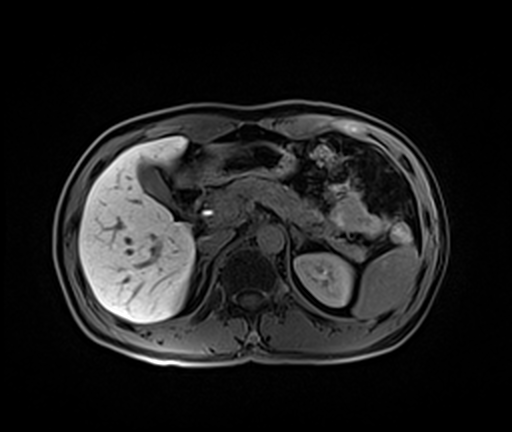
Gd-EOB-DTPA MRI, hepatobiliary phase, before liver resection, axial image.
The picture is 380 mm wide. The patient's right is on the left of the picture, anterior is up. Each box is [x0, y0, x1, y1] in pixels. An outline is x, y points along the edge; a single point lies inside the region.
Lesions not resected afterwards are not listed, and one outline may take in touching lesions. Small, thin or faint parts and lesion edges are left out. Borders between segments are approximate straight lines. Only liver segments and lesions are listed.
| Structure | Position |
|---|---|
| segment IV (left medial section) | [122, 136, 185, 165] |
| segment V (right anterior section, inferior) | [80, 156, 193, 247] |
| segment VI (right posterior section, inferior) | [80, 248, 193, 323] |
No resected lesion lies on this slice.